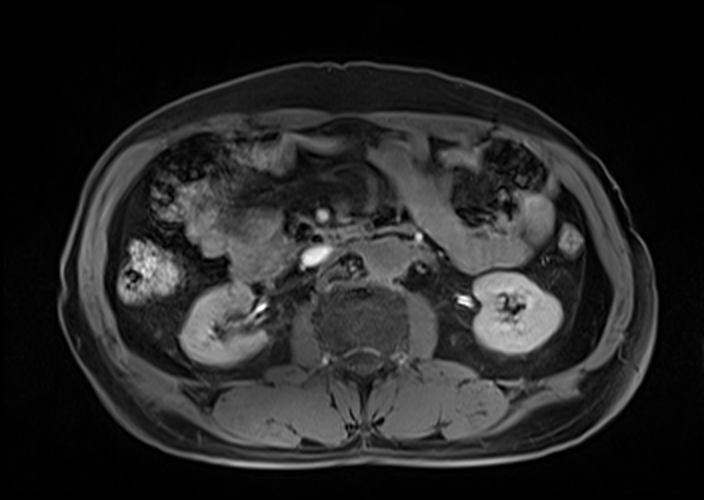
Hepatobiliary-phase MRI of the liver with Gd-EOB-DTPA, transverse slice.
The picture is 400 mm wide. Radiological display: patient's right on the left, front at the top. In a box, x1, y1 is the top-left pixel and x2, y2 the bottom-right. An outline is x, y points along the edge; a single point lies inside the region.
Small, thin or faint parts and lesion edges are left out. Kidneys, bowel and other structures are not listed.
The right paraspinal muscle group (erector spinae) is seen at x1=216 y1=386 x2=357 y2=447. The left paraspinal muscle group (erector spinae) is seen at x1=370 y1=382 x2=509 y2=439.